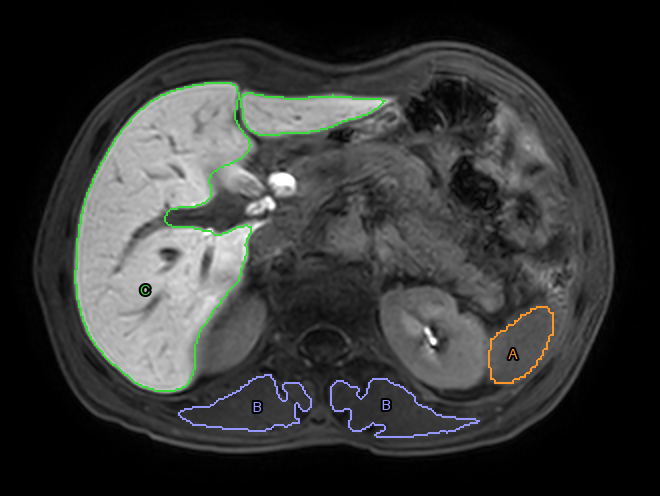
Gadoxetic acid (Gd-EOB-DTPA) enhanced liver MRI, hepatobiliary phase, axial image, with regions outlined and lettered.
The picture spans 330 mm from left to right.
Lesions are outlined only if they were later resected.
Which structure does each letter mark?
A: spleen
B: paraspinal muscle group (erector spinae)
C: liver